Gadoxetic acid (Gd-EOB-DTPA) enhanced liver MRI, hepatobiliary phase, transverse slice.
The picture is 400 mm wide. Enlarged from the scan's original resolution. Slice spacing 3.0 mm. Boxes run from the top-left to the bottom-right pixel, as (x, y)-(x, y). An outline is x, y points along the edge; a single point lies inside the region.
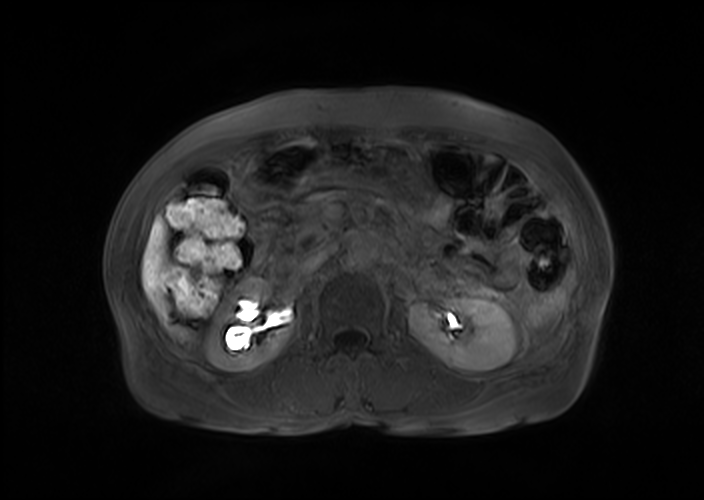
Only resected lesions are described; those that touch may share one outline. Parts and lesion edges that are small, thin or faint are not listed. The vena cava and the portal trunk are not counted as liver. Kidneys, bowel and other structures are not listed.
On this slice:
- Liver: outline (156, 214) (159, 214) (165, 226) (165, 233) (163, 234) (165, 238) (165, 255) (157, 270) (157, 293) (155, 294) (154, 305) (150, 301) (142, 283) (142, 264) (144, 263) (144, 250) (150, 237) (152, 220)
- Right paraspinal musculature: (304, 385)
- Left paraspinal musculature: (413, 387)
No lesion that was later resected is cut by this slice.